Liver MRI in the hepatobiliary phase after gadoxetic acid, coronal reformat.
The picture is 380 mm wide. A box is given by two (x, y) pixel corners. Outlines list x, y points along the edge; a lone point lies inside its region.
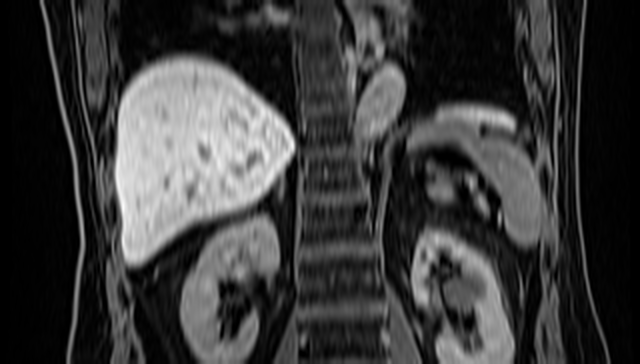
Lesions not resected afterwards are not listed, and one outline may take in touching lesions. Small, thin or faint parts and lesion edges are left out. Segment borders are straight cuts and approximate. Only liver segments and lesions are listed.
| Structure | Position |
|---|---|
| Couinaud segment II | outline (453, 106) (492, 106) (495, 111) (506, 111) (511, 117) (511, 125) (492, 125) (490, 120) (465, 120) (462, 115) (445, 115) (444, 112) |
| Couinaud segment VI | outline (116, 172) (277, 175) (256, 201) (236, 211) (223, 211) (221, 216) (191, 221) (146, 262) (133, 267) (126, 261) (122, 246) |
| Couinaud segment VII | outline (164, 56) (207, 56) (209, 61) (218, 61) (276, 111) (293, 137) (293, 150) (281, 170) (116, 171) (122, 97) (141, 71) (153, 61) (162, 61) |